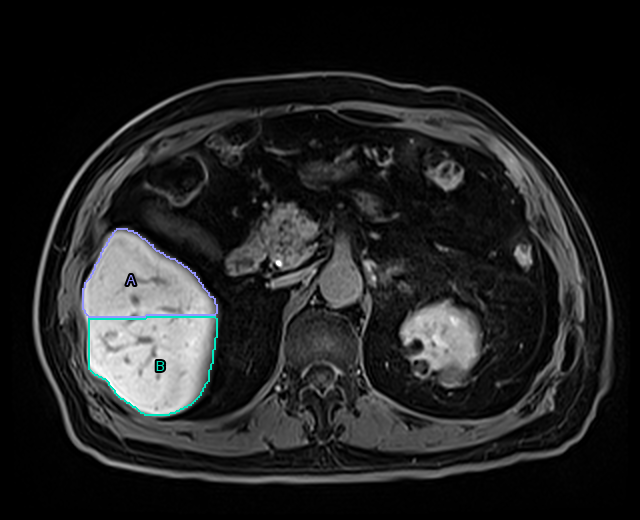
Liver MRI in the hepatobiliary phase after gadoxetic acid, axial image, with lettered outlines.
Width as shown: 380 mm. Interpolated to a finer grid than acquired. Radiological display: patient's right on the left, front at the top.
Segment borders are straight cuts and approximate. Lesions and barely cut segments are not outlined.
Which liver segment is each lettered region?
A: segment V (right anterior section, inferior)
B: segment VI (right posterior section, inferior)